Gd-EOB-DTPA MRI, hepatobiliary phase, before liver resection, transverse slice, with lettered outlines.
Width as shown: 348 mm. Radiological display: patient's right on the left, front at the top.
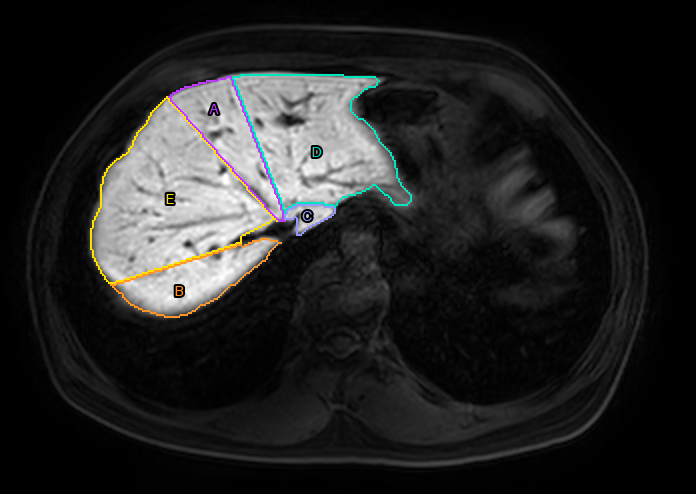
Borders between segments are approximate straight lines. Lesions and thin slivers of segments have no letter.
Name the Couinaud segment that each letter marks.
A: Couinaud segment IV
B: Couinaud segment VII
C: Couinaud segment I
D: Couinaud segment II
E: Couinaud segment VIII